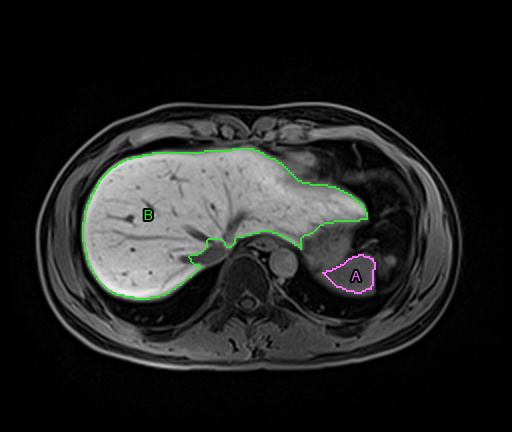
Liver MRI in the hepatobiliary phase after gadoxetic acid, axial image, with regions outlined and lettered.
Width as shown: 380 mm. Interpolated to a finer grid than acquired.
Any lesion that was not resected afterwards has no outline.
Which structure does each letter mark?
A: spleen
B: liver